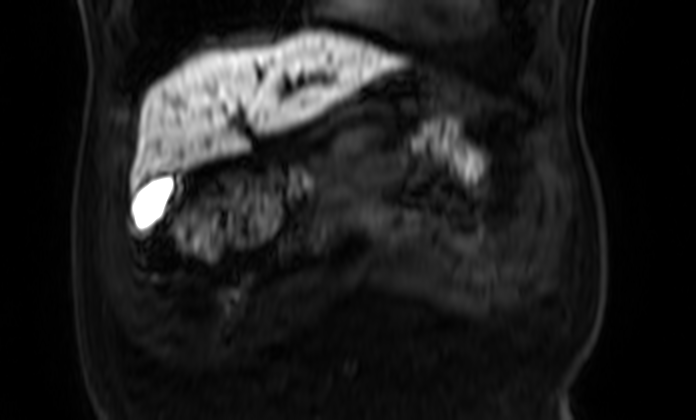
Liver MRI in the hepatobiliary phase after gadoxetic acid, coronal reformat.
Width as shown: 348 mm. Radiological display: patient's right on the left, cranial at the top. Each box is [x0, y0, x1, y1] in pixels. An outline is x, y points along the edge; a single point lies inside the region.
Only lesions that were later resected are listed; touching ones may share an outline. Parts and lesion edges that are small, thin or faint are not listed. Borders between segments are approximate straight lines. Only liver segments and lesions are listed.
{"segment II (left lateral section, superior)": "[240, 28, 409, 115]", "segment III (left lateral section, inferior)": "[242, 116, 313, 131]", "segment IV (left medial section)": "[182, 44, 251, 167]", "segment V (right anterior section, inferior)": "outline 140,148 181,148 181,167 163,167 160,171 153,171 141,181 136,194 130,177 138,162 136,153", "segment VIII (right anterior section, superior)": "outline 195,52 181,81 185,89 181,93 181,147 137,147 138,113 148,89 176,72 178,65 191,60"}
This slice passes through no resected lesion.